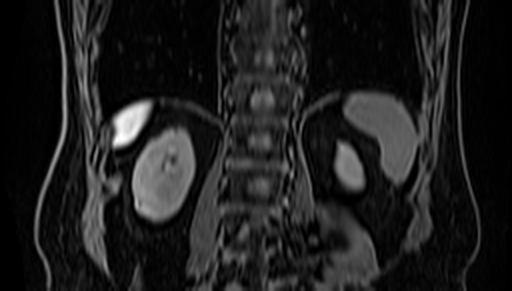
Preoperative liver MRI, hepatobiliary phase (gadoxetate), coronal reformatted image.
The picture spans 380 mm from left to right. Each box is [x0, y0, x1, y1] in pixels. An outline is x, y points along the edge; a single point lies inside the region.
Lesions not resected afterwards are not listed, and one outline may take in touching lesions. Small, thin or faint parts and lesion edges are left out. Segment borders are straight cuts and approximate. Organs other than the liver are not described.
Segment 6 lies at (127, 125).